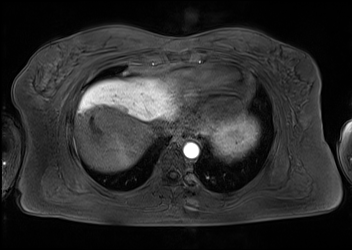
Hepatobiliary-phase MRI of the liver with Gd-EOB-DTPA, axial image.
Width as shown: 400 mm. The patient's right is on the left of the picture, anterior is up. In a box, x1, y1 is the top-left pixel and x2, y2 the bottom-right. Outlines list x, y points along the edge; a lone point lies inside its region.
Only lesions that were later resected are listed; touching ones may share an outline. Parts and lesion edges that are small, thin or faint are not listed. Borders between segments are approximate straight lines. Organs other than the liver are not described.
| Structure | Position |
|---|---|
| segment II | (239, 137) |
| segment IV | (152, 95) |
| segment VII | (107, 142) |
| segment VIII | (106, 98) |
| focal liver lesion | x1=74 y1=105 x2=149 y2=168; in segment VII, partly also segment VIII; 87 mm across on this slice; hypointense relative to the liver |